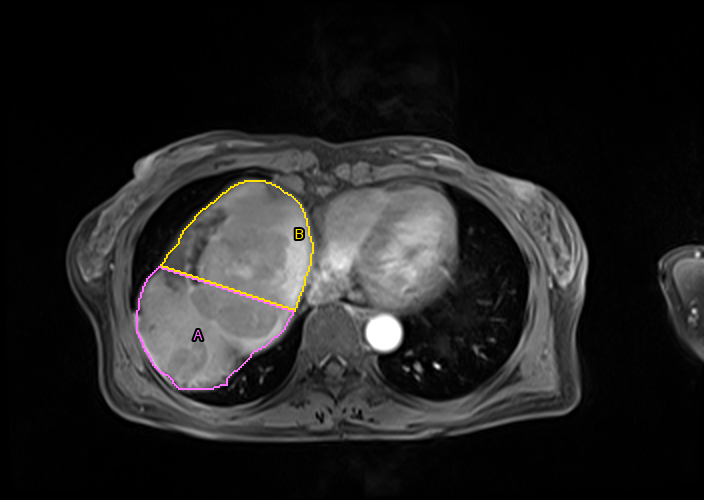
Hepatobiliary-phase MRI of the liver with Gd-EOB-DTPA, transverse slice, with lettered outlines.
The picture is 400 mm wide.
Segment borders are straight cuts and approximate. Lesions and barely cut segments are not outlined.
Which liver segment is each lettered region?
A: segment VII (right posterior section, superior)
B: segment VIII (right anterior section, superior)